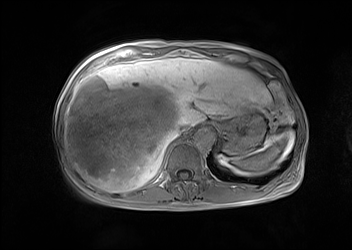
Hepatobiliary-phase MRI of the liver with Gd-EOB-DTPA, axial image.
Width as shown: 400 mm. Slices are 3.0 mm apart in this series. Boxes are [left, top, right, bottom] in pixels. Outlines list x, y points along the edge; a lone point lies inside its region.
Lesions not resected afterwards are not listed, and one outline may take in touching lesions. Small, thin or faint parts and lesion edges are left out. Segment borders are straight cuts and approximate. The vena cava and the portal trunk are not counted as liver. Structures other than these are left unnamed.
The liver lies at outline 167,58 209,60 249,71 266,86 273,105 271,107 247,107 236,113 220,117 210,117 206,114 206,118 203,121 194,125 180,124 180,133 166,146 156,173 147,182 120,191 109,191 95,186 79,174 71,163 65,148 64,115 76,87 86,76 113,64 133,64. Spleen: outline 281,142 285,142 285,146 280,153 275,159 267,163 264,167 260,169 247,169 239,167 237,164 235,164 235,160 246,160 247,158 258,156 259,154 266,152 267,150 277,143. Hepatic lesion: outline 94,75 102,77 109,87 159,86 171,94 175,105 174,128 165,133 164,141 159,145 141,180 127,189 108,189 84,179 67,154 65,130 69,108 79,86, lying in segments VII and VIII, longest diameter 140 mm here, hypointense to the surrounding liver.